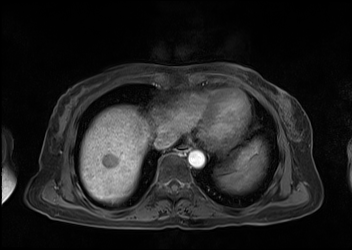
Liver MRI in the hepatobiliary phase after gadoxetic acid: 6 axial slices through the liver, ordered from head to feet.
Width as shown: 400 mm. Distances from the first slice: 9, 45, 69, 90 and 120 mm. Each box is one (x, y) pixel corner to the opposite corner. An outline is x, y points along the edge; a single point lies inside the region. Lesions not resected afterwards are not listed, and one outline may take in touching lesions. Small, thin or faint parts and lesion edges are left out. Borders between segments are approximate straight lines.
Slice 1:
Shows Couinaud segments IV, VII and VIII. Focal liver lesion at (102, 154) to (119, 167), in Couinaud segment VII, longest diameter 20 mm here, hypointense relative to the liver.
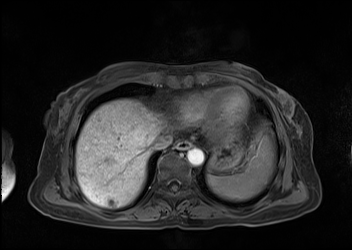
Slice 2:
Shows Couinaud segments IV, VII and VIII. Focal liver lesion at (104, 155) to (116, 165), in Couinaud segment VII, measuring 15 mm on this slice.
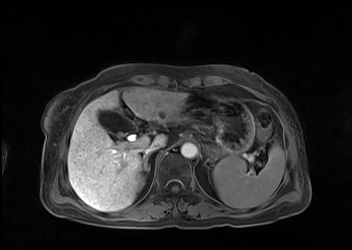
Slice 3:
Shows Couinaud segments I, III, IV, V and VI.
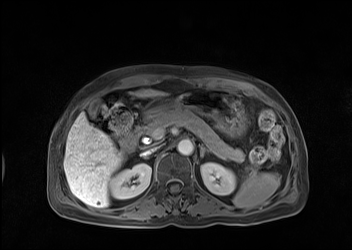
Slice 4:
Shows Couinaud segments III, V and VI.
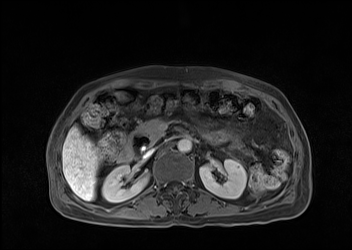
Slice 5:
Shows Couinaud segments V and VI.
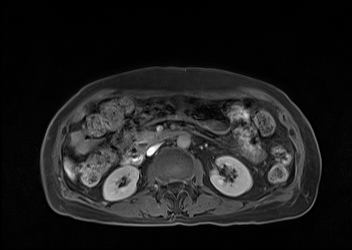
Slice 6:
Shows Couinaud segment VI.
Summary: focal liver lesion in Couinaud segment VII, up to 20 mm across; later resected. Pathology result on record: hepatocellular carcinoma. Non-tumoral liver on pathology: fibrosis or cirrhosis.